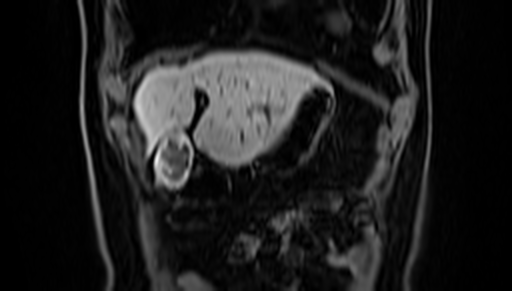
Preoperative liver MRI, hepatobiliary phase (gadoxetate), coronal reconstruction from the axial series.
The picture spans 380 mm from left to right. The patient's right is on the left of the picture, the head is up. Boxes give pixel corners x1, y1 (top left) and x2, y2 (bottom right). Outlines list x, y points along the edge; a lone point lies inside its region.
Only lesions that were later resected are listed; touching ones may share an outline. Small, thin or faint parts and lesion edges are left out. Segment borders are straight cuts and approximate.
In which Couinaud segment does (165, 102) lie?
Segment 4.
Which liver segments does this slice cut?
Segments 2, 3 and 4.
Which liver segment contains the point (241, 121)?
Segment 3.